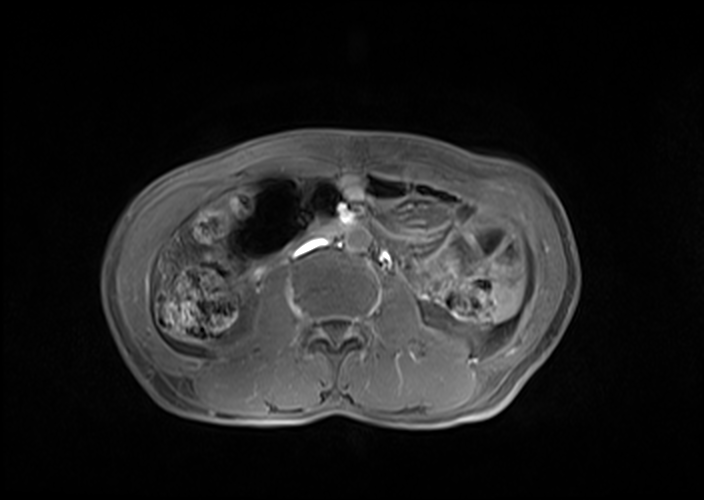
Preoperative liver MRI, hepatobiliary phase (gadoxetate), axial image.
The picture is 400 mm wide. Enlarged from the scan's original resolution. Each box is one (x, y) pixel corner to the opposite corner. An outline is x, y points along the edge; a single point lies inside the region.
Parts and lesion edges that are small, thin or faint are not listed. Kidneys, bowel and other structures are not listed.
{"right paraspinal muscle group (erector spinae)": "outline 274,348 300,358 327,360 331,381 325,384 321,403 313,411 280,411 275,403 268,403 265,413 228,413 200,395 198,376 208,366 241,364", "left paraspinal muscle group (erector spinae)": "(401, 380)"}